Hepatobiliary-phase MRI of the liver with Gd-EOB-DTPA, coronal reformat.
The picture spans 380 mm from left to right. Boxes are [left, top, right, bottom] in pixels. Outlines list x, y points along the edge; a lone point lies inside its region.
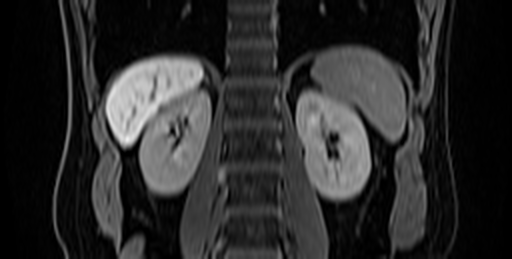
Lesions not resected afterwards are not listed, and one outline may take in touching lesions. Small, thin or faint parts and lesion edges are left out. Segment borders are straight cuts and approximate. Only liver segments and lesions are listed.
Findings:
- Segment 6: outline 111,93 179,93 179,95 171,96 165,104 161,104 143,122 135,140 130,145 123,145 118,140 106,112 106,102
- Segment 7: [112, 57, 201, 92]
No lesion that was later resected is cut by this slice.